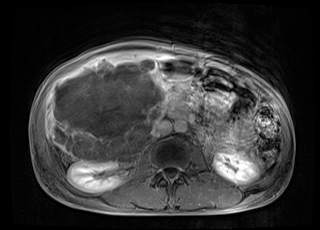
Preoperative liver MRI, hepatobiliary phase (gadoxetate), axial slice.
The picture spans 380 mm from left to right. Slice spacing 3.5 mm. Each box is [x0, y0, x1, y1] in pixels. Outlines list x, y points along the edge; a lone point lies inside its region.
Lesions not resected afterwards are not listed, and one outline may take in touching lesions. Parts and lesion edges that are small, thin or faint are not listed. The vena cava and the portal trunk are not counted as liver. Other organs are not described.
The liver is seen at [46, 50, 177, 162]. Right paraspinal musculature: [105, 186, 165, 209]. The left paraspinal musculature lies at [176, 181, 241, 209]. The focal liver lesion is seen at [53, 58, 164, 162], measuring 153 mm on this slice, hypointense to the surrounding liver.